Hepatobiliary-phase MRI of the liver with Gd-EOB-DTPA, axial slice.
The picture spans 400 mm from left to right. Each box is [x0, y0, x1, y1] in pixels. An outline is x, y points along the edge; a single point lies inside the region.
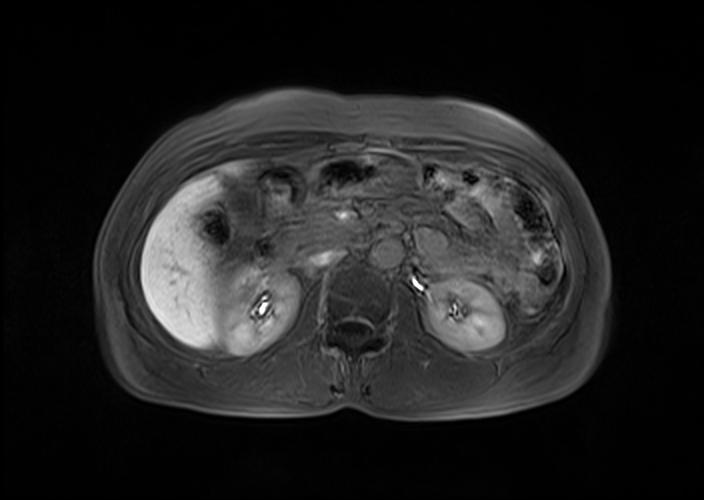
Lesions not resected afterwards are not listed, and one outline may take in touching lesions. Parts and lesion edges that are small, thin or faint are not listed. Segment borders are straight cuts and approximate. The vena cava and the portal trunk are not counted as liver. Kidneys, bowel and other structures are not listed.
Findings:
- Liver: outline 204,178 213,178 217,191 193,214 189,229 199,242 203,267 215,300 215,341 198,347 176,337 152,313 142,287 142,274 146,238 160,212 178,192
- Right paraspinal muscle group (erector spinae): (299, 377)
- Left paraspinal muscle group (erector spinae): (402, 380)
No lesion that was later resected is cut by this slice.